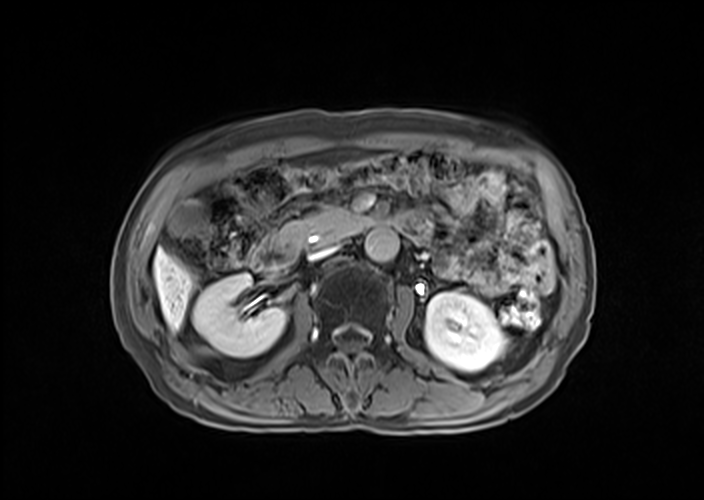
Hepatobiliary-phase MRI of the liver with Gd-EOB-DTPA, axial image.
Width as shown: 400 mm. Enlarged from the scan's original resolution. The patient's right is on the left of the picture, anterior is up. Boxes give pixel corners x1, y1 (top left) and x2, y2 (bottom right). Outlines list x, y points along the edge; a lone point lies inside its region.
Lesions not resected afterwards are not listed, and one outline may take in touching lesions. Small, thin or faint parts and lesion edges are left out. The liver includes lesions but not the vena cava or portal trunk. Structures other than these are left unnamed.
The liver occupies x1=154 y1=246 x2=191 y2=327. The right paraspinal muscle group (erector spinae) is seen at x1=222 y1=366 x2=345 y2=417. The left paraspinal muscle group (erector spinae) occupies x1=358 y1=368 x2=485 y2=417.